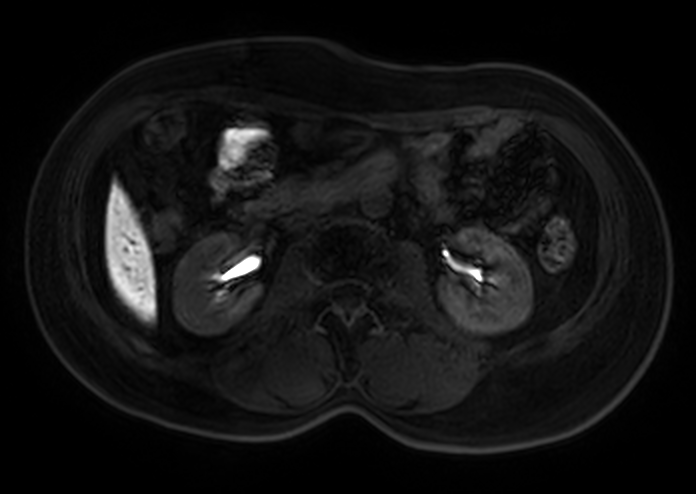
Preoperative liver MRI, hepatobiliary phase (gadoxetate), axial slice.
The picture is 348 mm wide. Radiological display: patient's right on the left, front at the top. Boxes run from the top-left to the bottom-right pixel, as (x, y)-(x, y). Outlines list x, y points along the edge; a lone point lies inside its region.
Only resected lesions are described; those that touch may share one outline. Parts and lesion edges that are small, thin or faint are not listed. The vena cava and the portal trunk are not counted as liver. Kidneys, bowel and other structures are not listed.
Located structures:
- Liver: outline (112, 184) (121, 186) (133, 217) (151, 244) (155, 258) (155, 323) (136, 317) (112, 285) (106, 261) (106, 210)
- Right back muscle group (paraspinal): outline (308, 330) (329, 342) (333, 369) (339, 377) (331, 389) (307, 405) (295, 409) (252, 409) (238, 405) (214, 385) (212, 372) (219, 370) (226, 358) (280, 332)
- Left back muscle group (paraspinal): outline (380, 324) (402, 334) (437, 332) (444, 342) (479, 356) (477, 373) (459, 397) (443, 405) (392, 407) (378, 401) (368, 391) (368, 370) (360, 361) (356, 342)
No resected lesion lies on this slice.